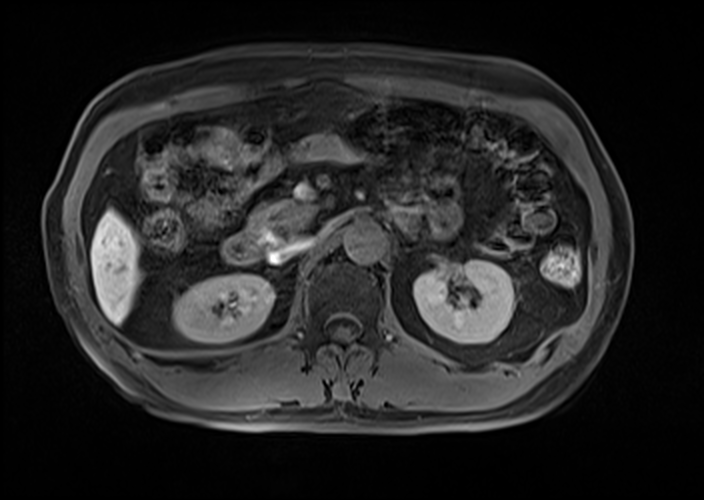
Liver MRI in the hepatobiliary phase after gadoxetic acid, transverse slice.
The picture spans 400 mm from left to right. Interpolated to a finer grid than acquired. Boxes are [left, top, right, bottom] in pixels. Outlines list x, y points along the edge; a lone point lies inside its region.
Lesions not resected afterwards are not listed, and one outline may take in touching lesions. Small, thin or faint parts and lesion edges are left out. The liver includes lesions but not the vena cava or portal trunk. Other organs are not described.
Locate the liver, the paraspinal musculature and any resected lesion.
Liver: outline 106,208 115,208 139,238 141,281 131,296 129,311 119,325 114,325 102,311 92,281 90,246. The right paraspinal musculature is seen at outline 276,350 301,352 306,372 313,372 324,356 335,360 339,375 323,384 323,403 284,401 269,407 222,407 190,401 164,385 166,378 178,374 221,374. The left paraspinal musculature lies at outline 388,350 413,352 456,374 507,374 517,380 517,387 511,395 477,407 370,405 362,399 362,384 352,379 350,368 354,360 371,356 373,369 379,372 380,360.
No resected lesion lies on this slice.